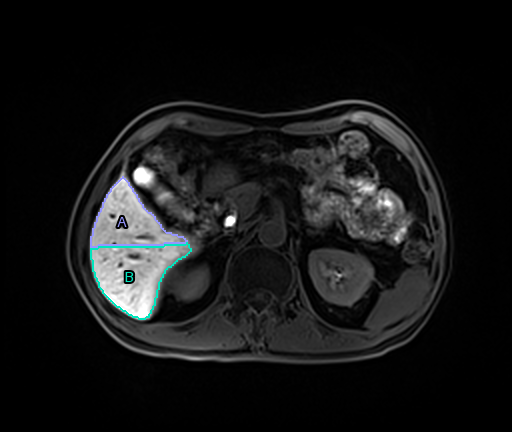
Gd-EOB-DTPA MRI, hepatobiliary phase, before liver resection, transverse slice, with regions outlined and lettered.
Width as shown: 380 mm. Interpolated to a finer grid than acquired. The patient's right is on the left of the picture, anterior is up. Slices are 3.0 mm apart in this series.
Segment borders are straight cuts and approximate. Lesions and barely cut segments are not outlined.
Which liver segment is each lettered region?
A: segment V
B: segment VI